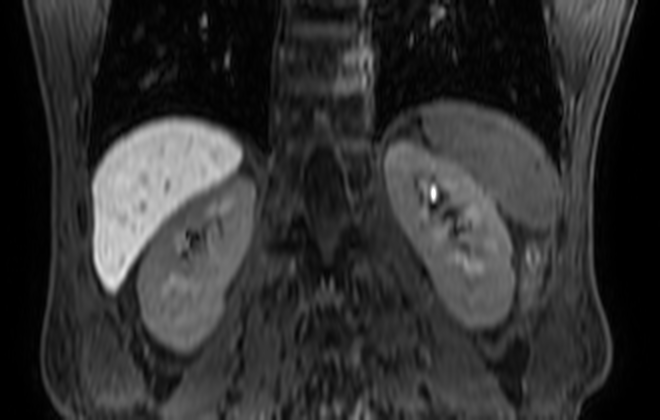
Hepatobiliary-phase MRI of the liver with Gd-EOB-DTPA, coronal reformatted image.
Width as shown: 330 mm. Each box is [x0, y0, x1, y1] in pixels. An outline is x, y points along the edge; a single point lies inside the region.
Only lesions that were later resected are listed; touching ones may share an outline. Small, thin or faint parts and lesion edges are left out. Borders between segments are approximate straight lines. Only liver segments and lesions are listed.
Segment 6 is seen at outline 95,180 217,182 171,211 139,249 121,282 116,287 107,287 94,258. Segment 7: [96, 120, 241, 179].
No lesion that was later resected is cut by this slice.